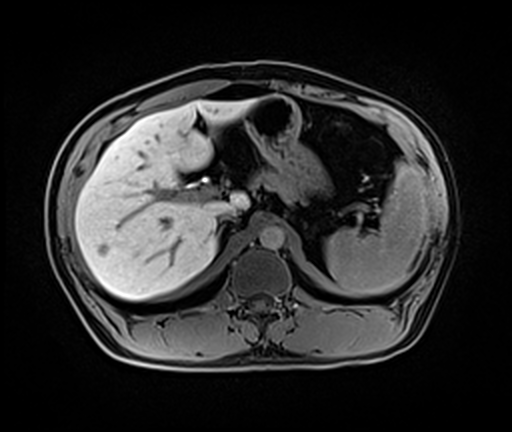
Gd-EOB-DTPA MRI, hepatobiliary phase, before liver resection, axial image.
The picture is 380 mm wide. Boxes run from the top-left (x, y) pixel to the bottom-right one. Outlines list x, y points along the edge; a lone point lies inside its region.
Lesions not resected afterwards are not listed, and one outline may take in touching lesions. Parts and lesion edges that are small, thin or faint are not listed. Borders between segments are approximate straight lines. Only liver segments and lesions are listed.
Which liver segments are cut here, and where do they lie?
Segment I is seen at (212, 192) to (249, 213). Segment III occupies (196, 100) to (255, 125). Segment IV is seen at outline 190,102 195,102 197,108 193,129 209,142 211,148 209,159 195,169 176,169 161,155 126,133 138,120 150,114 179,108. Segment V lies at outline 124,134 161,156 177,170 175,185 155,192 158,200 198,206 211,204 217,215 127,223 76,223 76,208 86,182 110,144. Segment VI occupies (76, 218) to (215, 299). The liver lesion is seen at (98, 244) to (109, 255), lying in segment VI, 10 mm across on this slice, darker than the surrounding parenchyma.